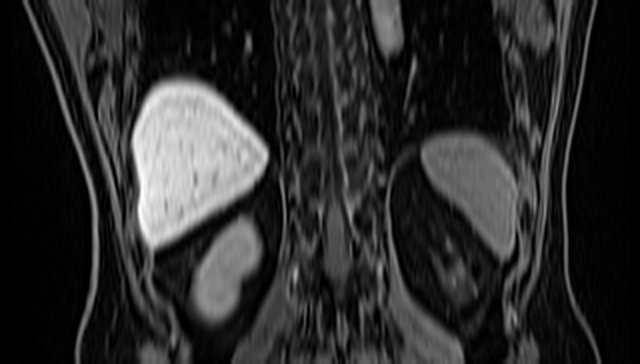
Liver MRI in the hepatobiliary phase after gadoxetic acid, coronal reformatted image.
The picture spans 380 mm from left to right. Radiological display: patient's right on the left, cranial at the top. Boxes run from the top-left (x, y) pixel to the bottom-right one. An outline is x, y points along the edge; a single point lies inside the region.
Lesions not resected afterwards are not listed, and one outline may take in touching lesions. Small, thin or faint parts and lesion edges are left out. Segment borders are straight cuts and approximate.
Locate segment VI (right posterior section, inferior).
Outline 138,172 259,172 259,175 248,191 243,191 218,211 211,211 203,221 189,226 180,237 174,237 172,242 163,242 160,247 149,247 138,216.
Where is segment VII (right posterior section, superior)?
Outline 163,81 198,81 220,96 243,125 254,131 263,142 267,153 263,170 138,171 132,145 136,122 150,92.
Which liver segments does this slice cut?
Segments VI and VII.
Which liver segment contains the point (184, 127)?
Segment VII (right posterior section, superior).